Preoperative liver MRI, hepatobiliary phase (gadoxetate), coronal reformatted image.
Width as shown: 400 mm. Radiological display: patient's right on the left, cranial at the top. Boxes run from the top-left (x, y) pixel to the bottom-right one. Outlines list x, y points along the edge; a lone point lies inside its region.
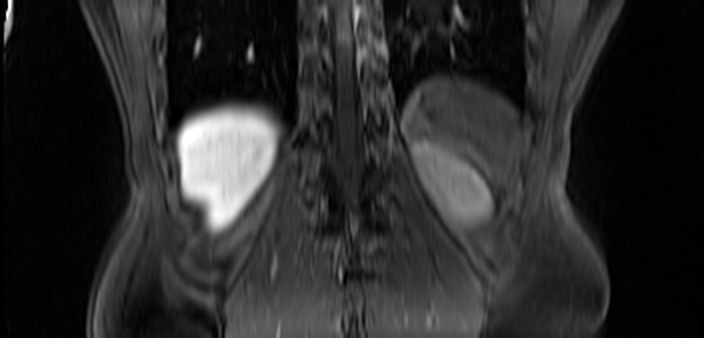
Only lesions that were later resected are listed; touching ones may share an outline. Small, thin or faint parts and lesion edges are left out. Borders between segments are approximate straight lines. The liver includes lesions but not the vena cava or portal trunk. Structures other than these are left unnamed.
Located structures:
- Liver: outline 207,111 252,111 255,116 268,121 271,127 276,127 279,133 267,178 255,186 237,215 218,231 210,230 212,223 208,220 204,202 189,200 182,188 182,133 189,121 195,121
- Spleen: outline 447,79 458,79 461,90 498,95 501,104 509,107 513,117 509,135 515,149 511,157 492,157 478,136 438,130 426,109 426,91 432,85 444,85
No lesion that was later resected is cut by this slice.